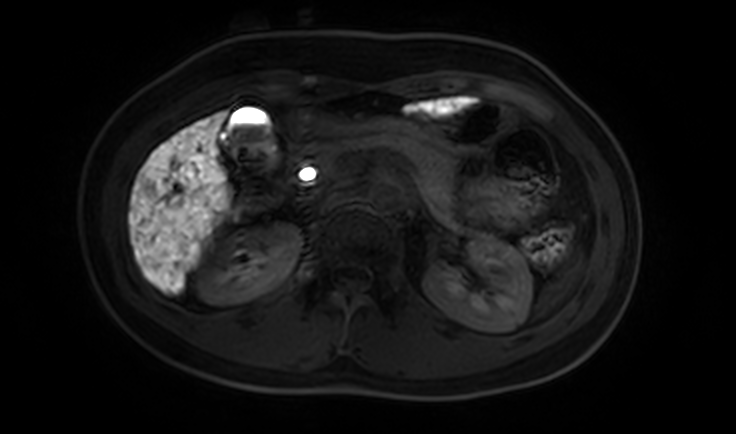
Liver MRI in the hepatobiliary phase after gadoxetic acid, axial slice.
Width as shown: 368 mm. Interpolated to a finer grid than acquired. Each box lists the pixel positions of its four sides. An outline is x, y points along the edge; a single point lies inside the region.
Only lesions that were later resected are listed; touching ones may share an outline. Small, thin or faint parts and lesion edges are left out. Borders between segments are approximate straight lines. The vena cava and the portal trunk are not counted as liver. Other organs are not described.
The liver is seen at outline (218, 114) (227, 114) (219, 126) (217, 145) (225, 169) (233, 176) (239, 205) (233, 211) (211, 212) (209, 231) (189, 264) (181, 291) (164, 295) (146, 283) (128, 247) (126, 216) (132, 186) (140, 166) (160, 144) (178, 132) (185, 132) (192, 124) and outline (454, 96) (465, 96) (466, 98) (473, 99) (468, 101) (457, 113) (444, 115) (443, 117) (436, 117) (423, 109) (408, 107) (412, 104) (419, 104) (420, 102) (445, 100) (446, 98) (453, 98). Spleen: outline (572, 262) (579, 262) (583, 266) (581, 277) (571, 288) (569, 295) (553, 311) (550, 311) (543, 319) (538, 319) (534, 315) (534, 306) (540, 301) (542, 292) (546, 289) (546, 286). The right paraspinal muscle group is seen at outline (292, 292) (303, 294) (306, 310) (316, 304) (329, 304) (339, 312) (339, 341) (331, 348) (331, 357) (321, 365) (260, 365) (212, 351) (198, 341) (198, 326) (251, 314). The left paraspinal muscle group occupies outline (404, 308) (425, 310) (447, 322) (443, 328) (446, 340) (481, 340) (501, 348) (501, 353) (477, 367) (445, 373) (380, 371) (360, 361) (352, 347) (358, 314) (397, 316) (398, 310).